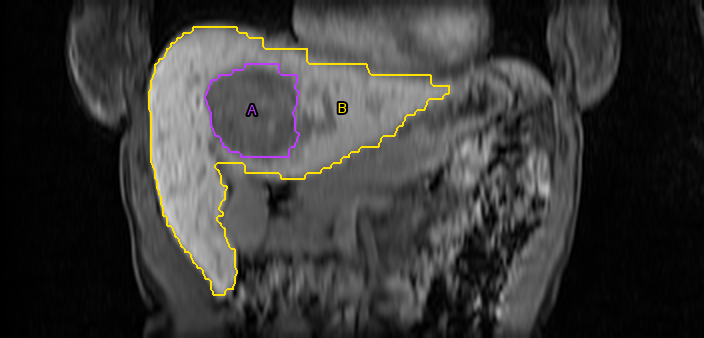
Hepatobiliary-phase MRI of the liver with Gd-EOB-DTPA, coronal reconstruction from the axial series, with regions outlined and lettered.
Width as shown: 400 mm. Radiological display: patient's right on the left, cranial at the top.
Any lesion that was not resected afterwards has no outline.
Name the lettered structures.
A: focal liver lesion (later resected)
B: liver